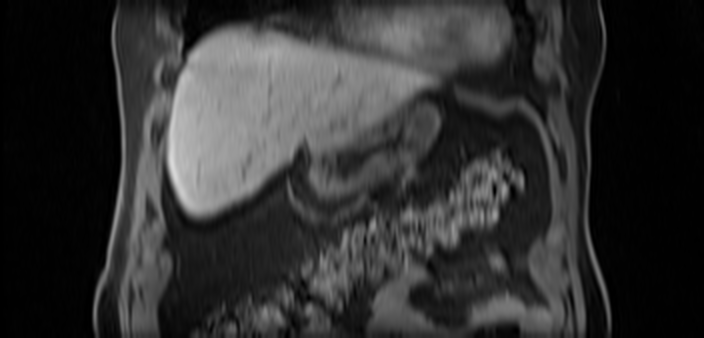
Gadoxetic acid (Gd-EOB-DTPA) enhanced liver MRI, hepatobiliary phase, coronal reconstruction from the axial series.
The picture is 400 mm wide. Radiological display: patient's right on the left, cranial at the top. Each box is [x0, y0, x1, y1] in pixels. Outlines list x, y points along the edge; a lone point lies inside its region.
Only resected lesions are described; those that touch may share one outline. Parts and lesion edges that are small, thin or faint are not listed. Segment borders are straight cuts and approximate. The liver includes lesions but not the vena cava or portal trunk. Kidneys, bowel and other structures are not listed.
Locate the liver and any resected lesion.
The liver lies at [166, 26, 433, 216].